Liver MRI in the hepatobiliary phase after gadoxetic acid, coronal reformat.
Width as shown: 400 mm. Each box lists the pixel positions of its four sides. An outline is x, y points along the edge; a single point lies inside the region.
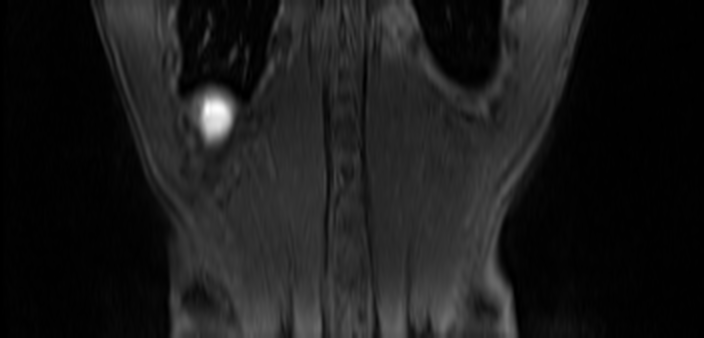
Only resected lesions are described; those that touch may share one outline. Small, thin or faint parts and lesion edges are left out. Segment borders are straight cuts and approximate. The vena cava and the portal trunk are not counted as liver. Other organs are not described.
The liver occupies left=190, top=95, right=237, bottom=136.